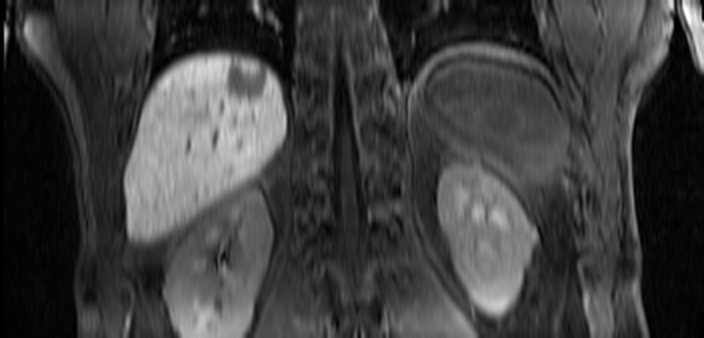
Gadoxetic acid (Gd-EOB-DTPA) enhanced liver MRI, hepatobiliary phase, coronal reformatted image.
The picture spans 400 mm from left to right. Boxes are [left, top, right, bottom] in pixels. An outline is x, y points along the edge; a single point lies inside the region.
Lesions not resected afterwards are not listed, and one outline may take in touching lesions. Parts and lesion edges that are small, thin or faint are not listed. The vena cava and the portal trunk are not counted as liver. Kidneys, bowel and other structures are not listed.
The liver occupies [124, 53, 285, 242]. The spleen lies at [430, 63, 567, 184]. The lesion lies at [228, 58, 265, 99], 28 mm across on this slice, hypointense to the surrounding liver.